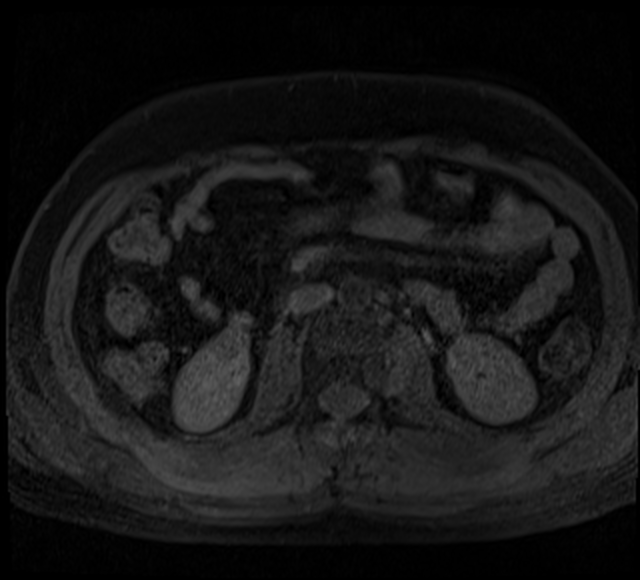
Gadoxetic acid (Gd-EOB-DTPA) enhanced liver MRI, hepatobiliary phase, transverse slice.
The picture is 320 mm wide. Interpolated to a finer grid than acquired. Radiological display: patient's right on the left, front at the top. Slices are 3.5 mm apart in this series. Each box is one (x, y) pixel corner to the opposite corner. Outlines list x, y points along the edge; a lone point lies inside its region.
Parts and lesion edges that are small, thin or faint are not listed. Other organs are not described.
Located structures:
- Right paraspinal muscle group (erector spinae): (160, 430) to (339, 497)
- Left paraspinal muscle group (erector spinae): (354, 430) to (533, 495)